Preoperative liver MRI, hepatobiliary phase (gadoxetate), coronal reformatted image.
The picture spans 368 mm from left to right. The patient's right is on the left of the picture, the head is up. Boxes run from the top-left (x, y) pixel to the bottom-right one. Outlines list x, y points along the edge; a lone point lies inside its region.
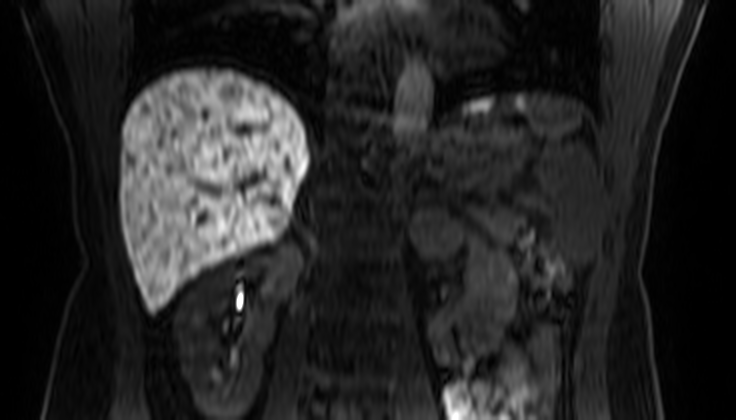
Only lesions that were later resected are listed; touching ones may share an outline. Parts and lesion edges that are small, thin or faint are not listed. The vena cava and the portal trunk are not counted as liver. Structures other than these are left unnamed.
{"liver": "outline 207,64 244,72 267,88 274,88 287,101 305,129 307,166 291,201 285,230 276,239 199,267 194,275 175,285 166,307 149,311 132,278 134,273 128,266 128,253 122,242 124,233 120,230 118,193 124,125 134,101 149,84 164,80 169,72 204,68 and outline 499,92 514,92 517,96 528,96 531,92 564,92 585,109 577,117 581,126 560,139 543,139 538,129 519,112 516,115 493,115 490,111 462,110 470,108 470,101 479,96 496,96", "spleen": "outline 557,144 582,144 588,148 599,177 597,186 603,189 597,197 597,214 605,222 599,229 599,242 593,245 593,258 580,267 574,266 554,234 556,197 548,194 538,174 544,157", "focal liver lesion": "outline 499,92 514,92 515,93 513,106 517,109 516,115 493,115 492,114 492,109 496,106 496,97 and outline 531,92 564,92 570,96 585,109 577,117 581,126 560,139 543,139 538,129 520,114 530,110 524,106 524,97; measuring 32 mm on this slice (largest piece)"}